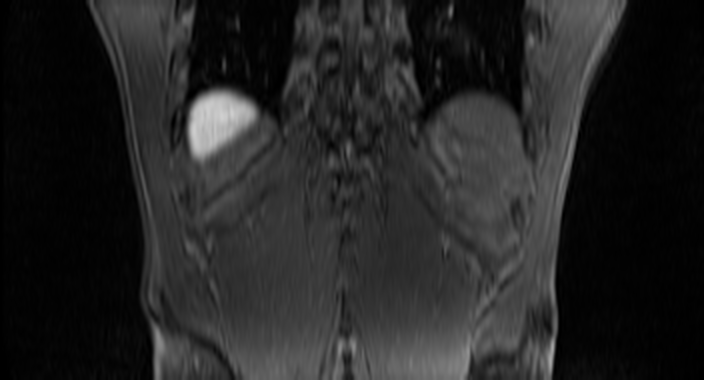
Preoperative liver MRI, hepatobiliary phase (gadoxetate), coronal reformat.
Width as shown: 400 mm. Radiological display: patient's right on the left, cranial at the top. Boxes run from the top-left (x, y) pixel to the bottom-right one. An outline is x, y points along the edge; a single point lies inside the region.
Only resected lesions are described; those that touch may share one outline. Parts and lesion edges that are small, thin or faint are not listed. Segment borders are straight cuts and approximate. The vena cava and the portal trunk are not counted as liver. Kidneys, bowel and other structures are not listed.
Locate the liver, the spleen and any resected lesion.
The liver lies at (188, 90) to (255, 163). Spleen: (446, 100) to (519, 141).